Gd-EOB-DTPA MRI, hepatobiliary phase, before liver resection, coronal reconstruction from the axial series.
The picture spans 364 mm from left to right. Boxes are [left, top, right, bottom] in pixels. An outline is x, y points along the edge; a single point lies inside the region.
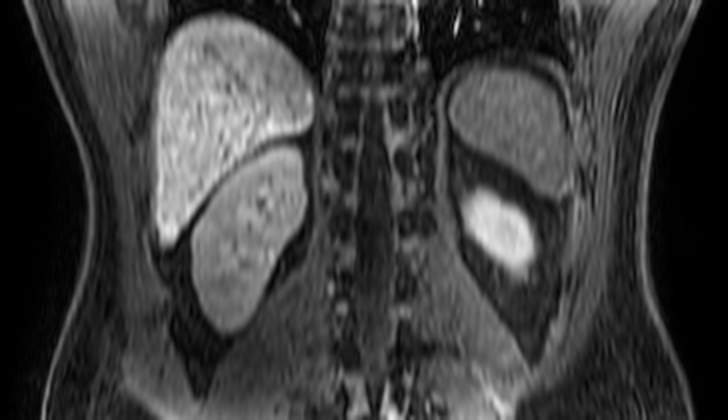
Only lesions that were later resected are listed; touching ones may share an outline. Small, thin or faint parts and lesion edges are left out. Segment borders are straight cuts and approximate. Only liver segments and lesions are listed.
Anatomy and findings:
- Segment VI: outline 158,124 305,126 294,135 267,139 247,151 221,173 177,234 172,239 163,239 156,218
- Segment VII: [158, 16, 311, 123]